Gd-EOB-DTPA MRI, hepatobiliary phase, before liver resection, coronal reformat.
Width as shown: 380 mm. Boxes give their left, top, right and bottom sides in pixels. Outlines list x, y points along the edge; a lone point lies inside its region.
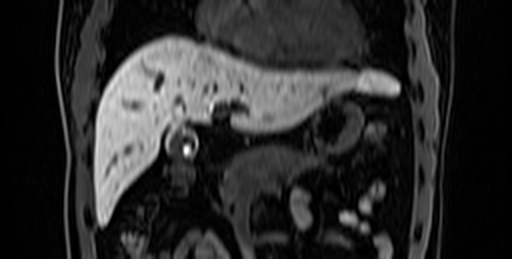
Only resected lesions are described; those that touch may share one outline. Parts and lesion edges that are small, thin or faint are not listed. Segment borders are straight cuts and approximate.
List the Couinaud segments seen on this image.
Segments II, III, IV, V and VIII.
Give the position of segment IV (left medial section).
left=184, top=36, right=225, bottom=124.
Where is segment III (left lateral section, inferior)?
left=230, top=109, right=313, bottom=133.
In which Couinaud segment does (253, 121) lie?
Segment III (left lateral section, inferior).
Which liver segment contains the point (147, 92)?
Segment VIII (right anterior section, superior).